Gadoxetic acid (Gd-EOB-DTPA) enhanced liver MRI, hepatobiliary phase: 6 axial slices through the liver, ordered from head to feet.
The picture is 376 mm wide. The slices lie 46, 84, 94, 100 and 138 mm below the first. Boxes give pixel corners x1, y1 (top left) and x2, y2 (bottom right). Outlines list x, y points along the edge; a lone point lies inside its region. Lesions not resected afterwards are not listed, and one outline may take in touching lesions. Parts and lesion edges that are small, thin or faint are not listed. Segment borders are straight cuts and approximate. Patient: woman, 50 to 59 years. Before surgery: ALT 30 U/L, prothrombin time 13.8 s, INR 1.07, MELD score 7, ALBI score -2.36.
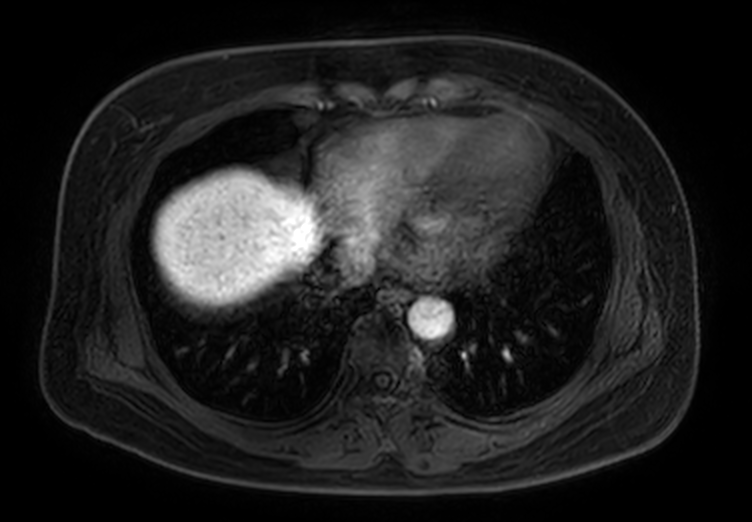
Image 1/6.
Seen here: segments IV, VII and VIII.
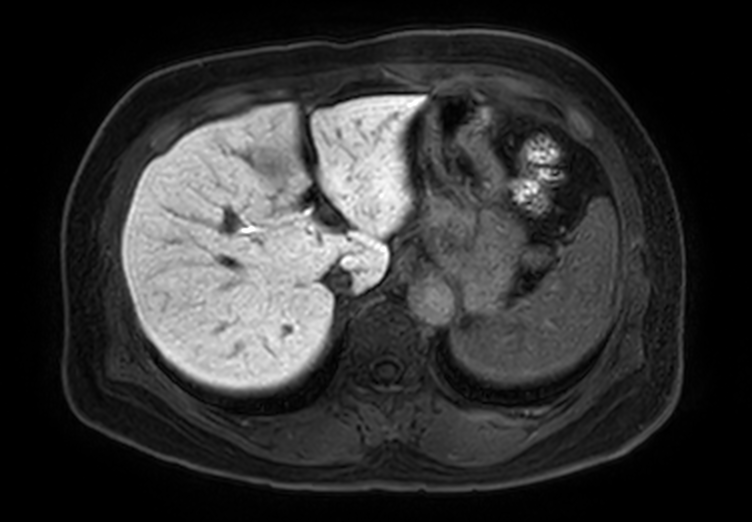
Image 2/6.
Seen here: segments I, III, IV, VII and VIII.
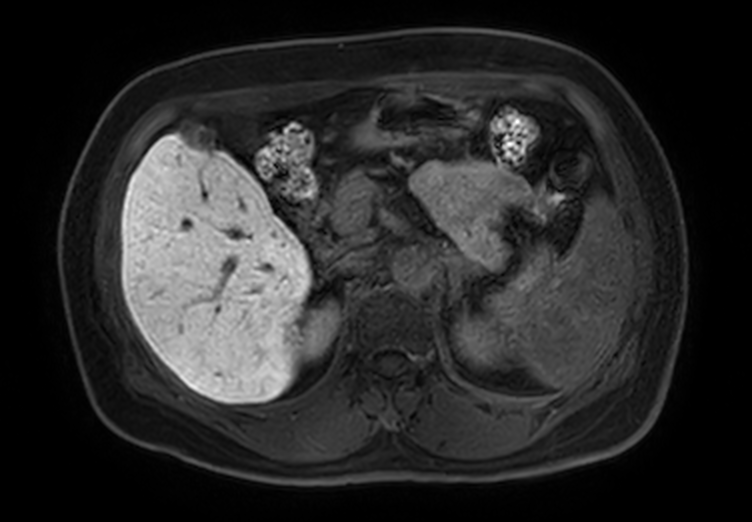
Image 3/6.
Seen here: segments V and VI. Hepatic lesion at x1=180 y1=120 x2=223 y2=151, located in segment V, longest diameter 24 mm here, hypointense relative to the liver.
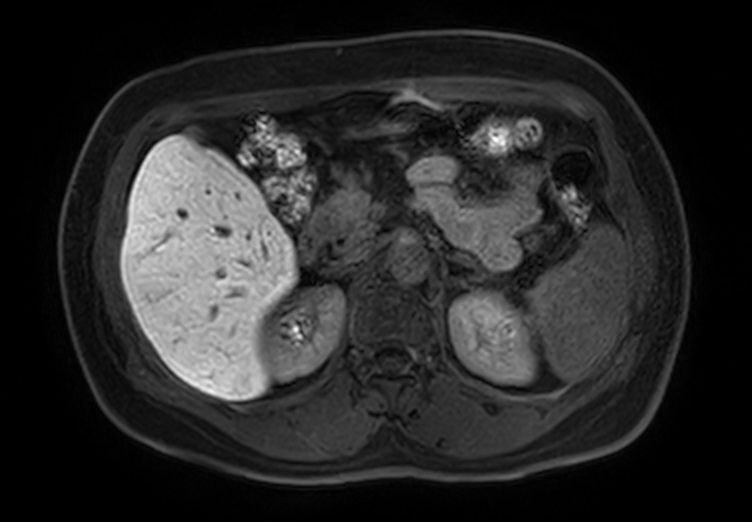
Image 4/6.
Seen here: segments V and VI. Hepatic lesion at x1=182 y1=124 x2=205 y2=145, in segment V, longest diameter 14 mm here, hypointense relative to the liver.
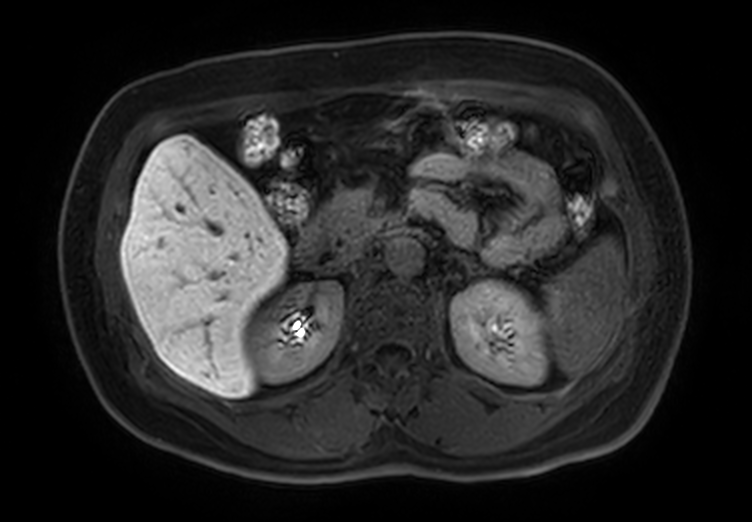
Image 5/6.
Seen here: segments V and VI.
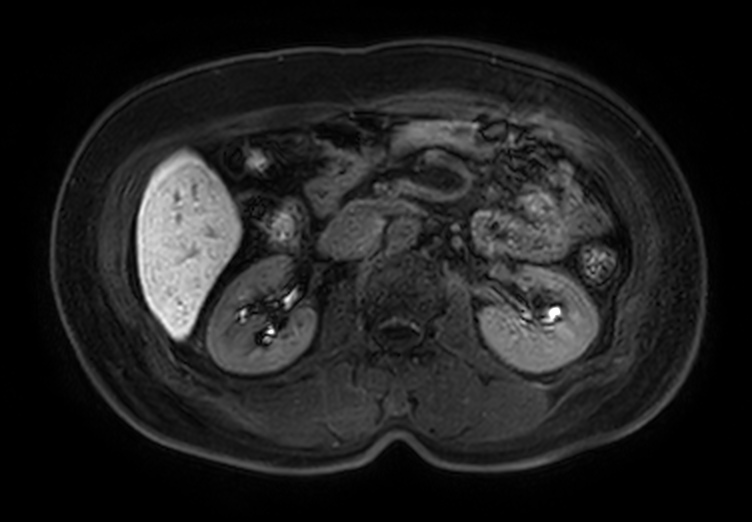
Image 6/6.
Seen here: segments V and VI.
Impression: hepatic lesion in segment V, up to 24 mm across; later resected. Histology of the resected specimen: hepatocellular carcinoma.
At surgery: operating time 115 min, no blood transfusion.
Outcome: no grade B/C post-hepatectomy liver failure.